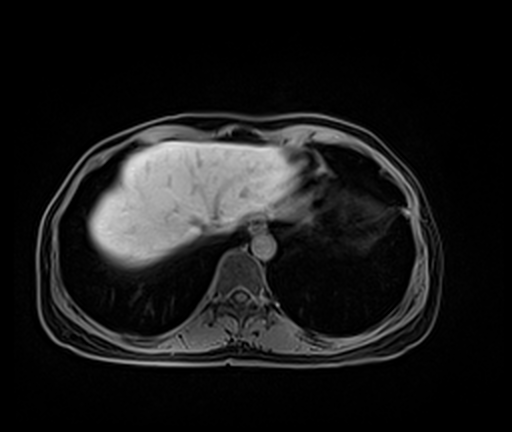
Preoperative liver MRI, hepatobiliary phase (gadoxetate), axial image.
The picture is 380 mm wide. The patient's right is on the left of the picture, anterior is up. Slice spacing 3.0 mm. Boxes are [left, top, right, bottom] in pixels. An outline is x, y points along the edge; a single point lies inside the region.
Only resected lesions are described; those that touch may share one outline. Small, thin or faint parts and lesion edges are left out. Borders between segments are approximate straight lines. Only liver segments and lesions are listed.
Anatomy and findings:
- Segment II: [208, 144, 303, 225]
- Segment IV: outline 162,142 207,144 215,188 217,223 198,225 175,205 124,171 124,164 130,156
- Segment VII: outline 168,248 171,249 167,253 164,253 157,259 154,259 149,263 144,263 143,265 124,265 118,261 141,258 142,256 147,256 148,254 153,254 154,252 161,252 162,250 167,250
- Segment VIII: outline 122,172 129,174 142,186 183,212 199,226 199,231 189,241 141,257 114,259 104,253 90,231 90,218 100,200 116,187